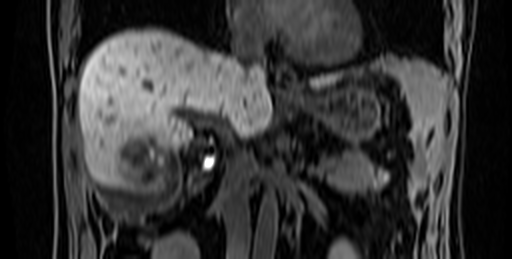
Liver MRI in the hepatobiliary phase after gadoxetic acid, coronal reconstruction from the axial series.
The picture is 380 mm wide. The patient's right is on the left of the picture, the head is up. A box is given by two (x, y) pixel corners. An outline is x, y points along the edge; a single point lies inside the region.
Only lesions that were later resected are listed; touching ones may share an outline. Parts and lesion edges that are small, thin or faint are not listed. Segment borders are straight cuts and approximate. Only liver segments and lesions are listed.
{"segment I": "outline (252, 65) (261, 65) (267, 78) (263, 83) (269, 94) (273, 110) (269, 116) (273, 120) (262, 133) (239, 137) (232, 122) (226, 120) (226, 110) (234, 94) (244, 87) (242, 82) (250, 75)", "segment II": "outline (319, 73) (342, 73) (343, 75) (339, 76) (334, 84) (327, 84) (324, 88) (315, 88) (310, 83) (310, 78) (316, 77)", "segment IV": "outline (239, 77) (239, 88) (237, 91) (233, 94) (229, 102) (229, 104) (228, 104) (228, 94) (224, 86) (225, 85) (232, 85)", "segment V": "outline (81, 117) (183, 117) (189, 122) (189, 128) (173, 130) (191, 136) (177, 146) (183, 154) (183, 184) (179, 197) (161, 207) (165, 213) (113, 218) (100, 205) (94, 191) (86, 189) (104, 183) (91, 181) (94, 171) (84, 164)", "segment VIII": "outline (141, 24) (174, 28) (184, 40) (194, 40) (209, 57) (235, 57) (239, 76) (223, 86) (227, 108) (185, 112) (183, 116) (76, 116) (88, 53) (111, 32)", "focal liver lesion": "outline (126, 138) (155, 138) (167, 154) (177, 154) (163, 167) (163, 184) (157, 187) (159, 197) (168, 198) (169, 205) (112, 209) (108, 201) (98, 201) (97, 194) (124, 189) (112, 159); in segment V; 68 mm across on this slice; darker than the surrounding parenchyma"}